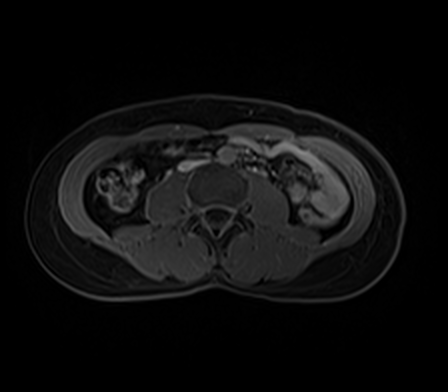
Gd-EOB-DTPA MRI, hepatobiliary phase, before liver resection, axial image.
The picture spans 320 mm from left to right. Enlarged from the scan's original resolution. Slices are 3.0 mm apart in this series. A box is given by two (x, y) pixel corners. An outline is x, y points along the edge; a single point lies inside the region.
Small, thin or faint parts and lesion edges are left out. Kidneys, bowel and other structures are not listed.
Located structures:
- Right paraspinal musculature: outline (166, 230) (191, 234) (203, 244) (209, 265) (199, 277) (150, 277) (132, 261) (128, 253) (132, 244)
- Left paraspinal musculature: outline (248, 234) (269, 234) (297, 244) (309, 250) (309, 261) (301, 271) (287, 277) (260, 277) (251, 281) (234, 277) (224, 267) (228, 248) (236, 238)